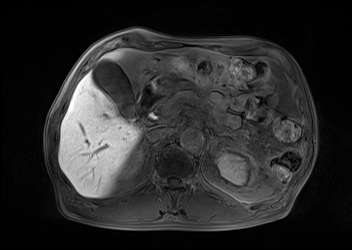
Gadoxetic acid (Gd-EOB-DTPA) enhanced liver MRI, hepatobiliary phase, axial slice.
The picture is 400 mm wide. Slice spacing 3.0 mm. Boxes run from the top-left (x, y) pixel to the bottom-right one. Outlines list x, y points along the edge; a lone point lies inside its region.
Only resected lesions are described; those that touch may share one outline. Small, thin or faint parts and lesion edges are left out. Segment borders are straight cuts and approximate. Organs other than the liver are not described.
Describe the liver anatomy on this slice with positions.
Couinaud segment IV lies at outline 118,48 123,48 123,52 122,53 122,57 121,58 120,58 119,59 103,58 103,55 104,54 108,53 109,52 111,52 115,49 117,49. Couinaud segment V is seen at outline 91,70 91,79 95,86 113,104 117,114 124,118 137,131 137,139 133,143 60,143 62,119 66,114 73,92 76,85. Couinaud segment VI is seen at outline 60,144 134,144 113,180 108,194 104,197 87,197 76,190 71,181 60,167 58,161.
This slice passes through no resected lesion.